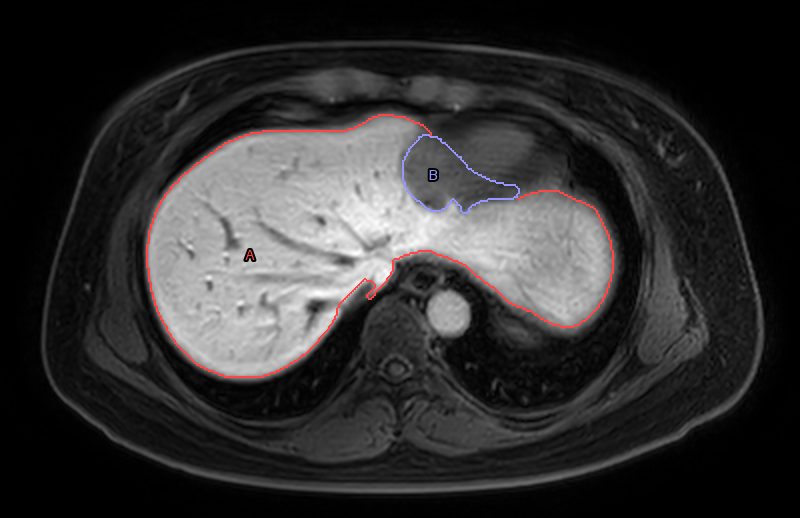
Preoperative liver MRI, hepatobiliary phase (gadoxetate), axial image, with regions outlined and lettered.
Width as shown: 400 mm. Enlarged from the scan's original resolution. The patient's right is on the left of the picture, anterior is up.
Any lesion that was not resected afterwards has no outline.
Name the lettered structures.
A: liver
B: lesion (later resected)